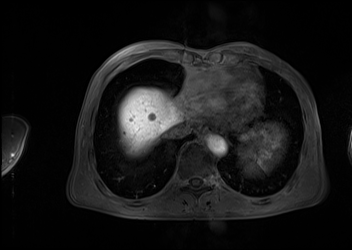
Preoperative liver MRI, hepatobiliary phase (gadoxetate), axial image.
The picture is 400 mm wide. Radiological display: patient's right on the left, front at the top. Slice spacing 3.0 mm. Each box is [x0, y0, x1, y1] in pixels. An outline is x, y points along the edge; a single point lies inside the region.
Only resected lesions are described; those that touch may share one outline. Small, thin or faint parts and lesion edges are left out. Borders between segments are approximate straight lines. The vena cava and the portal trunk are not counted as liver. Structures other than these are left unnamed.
{"liver": "[120, 89, 179, 154]"}
This slice passes through no resected lesion.